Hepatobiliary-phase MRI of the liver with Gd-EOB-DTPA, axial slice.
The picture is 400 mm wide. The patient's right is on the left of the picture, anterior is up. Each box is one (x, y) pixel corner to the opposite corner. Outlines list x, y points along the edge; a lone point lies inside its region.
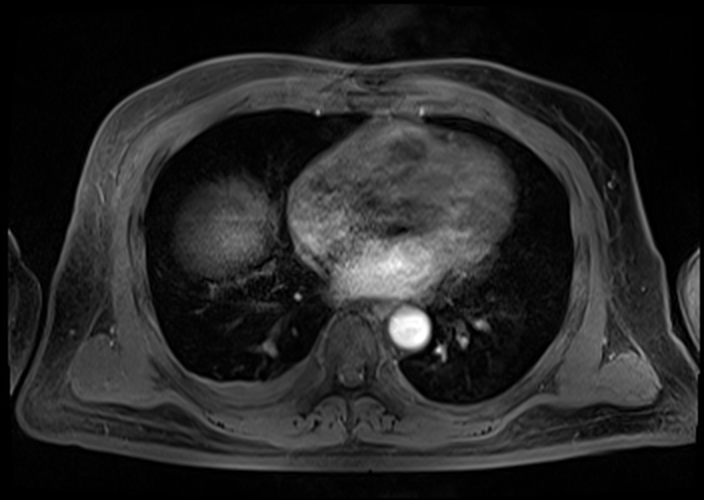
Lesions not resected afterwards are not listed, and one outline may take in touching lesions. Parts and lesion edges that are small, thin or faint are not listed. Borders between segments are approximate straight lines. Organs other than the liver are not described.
Segment VII is seen at (176, 178) to (271, 275).
This slice passes through no resected lesion.